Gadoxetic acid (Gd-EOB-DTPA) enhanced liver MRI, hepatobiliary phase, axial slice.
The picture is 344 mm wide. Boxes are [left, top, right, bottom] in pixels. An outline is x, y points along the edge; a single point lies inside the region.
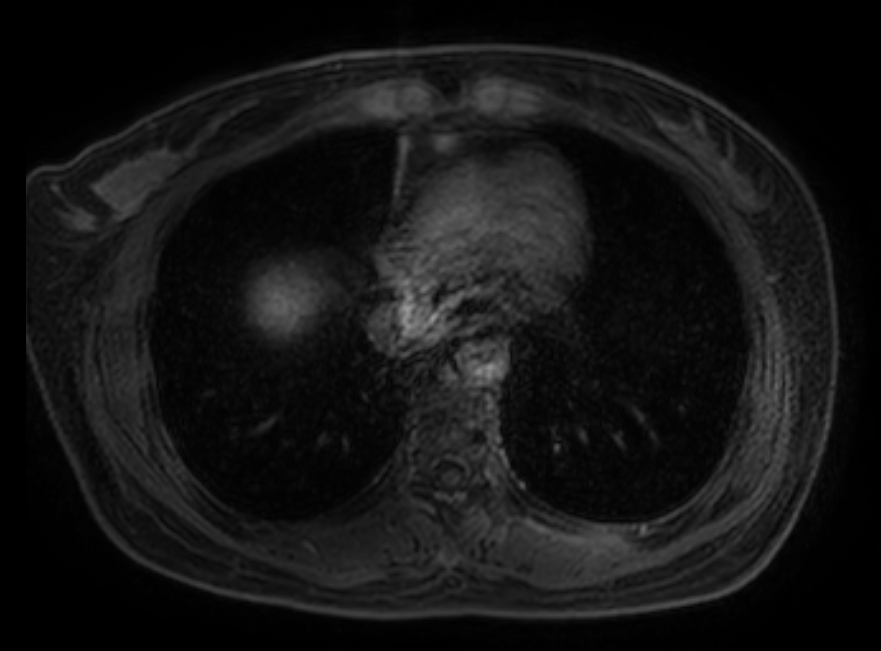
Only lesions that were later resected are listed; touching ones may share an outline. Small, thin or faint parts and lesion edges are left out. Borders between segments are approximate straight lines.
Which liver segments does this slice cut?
S8.
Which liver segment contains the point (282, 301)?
S8.